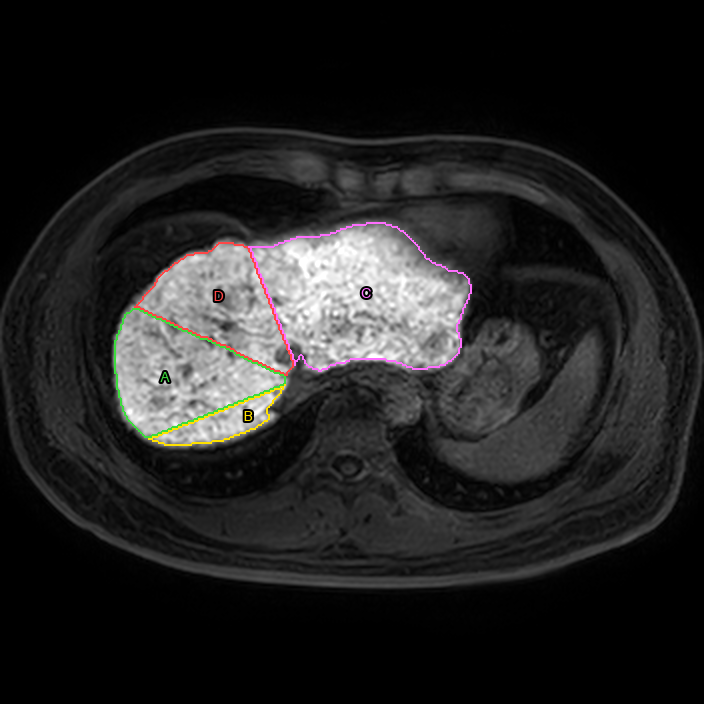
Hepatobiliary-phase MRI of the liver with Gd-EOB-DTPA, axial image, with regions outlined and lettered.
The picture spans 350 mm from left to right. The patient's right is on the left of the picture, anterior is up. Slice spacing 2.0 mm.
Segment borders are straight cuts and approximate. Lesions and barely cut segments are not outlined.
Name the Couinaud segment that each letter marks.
A: segment VIII
B: segment VII
C: segment II
D: segment IV